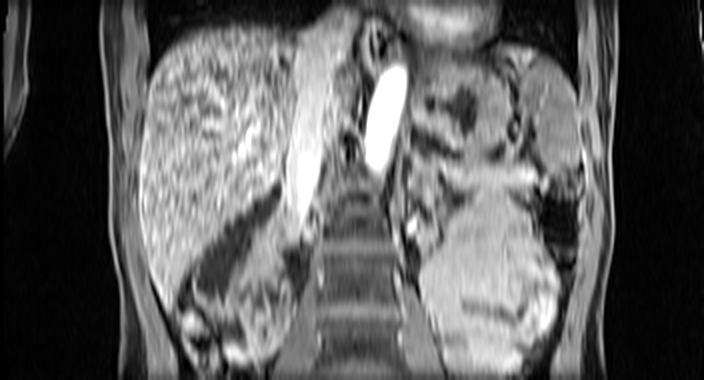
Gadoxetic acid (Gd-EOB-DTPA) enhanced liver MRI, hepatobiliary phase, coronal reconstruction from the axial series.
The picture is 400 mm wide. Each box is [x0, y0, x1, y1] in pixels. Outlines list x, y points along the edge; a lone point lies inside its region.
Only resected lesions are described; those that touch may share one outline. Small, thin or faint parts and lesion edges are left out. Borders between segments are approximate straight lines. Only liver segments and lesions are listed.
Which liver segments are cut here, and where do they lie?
Segment V lies at outline 144,132 289,132 283,167 275,178 259,178 257,188 237,207 237,215 221,215 219,230 197,244 195,262 181,281 174,305 162,304 140,230 138,175. Segment VIII: outline 191,26 272,26 273,35 289,43 289,51 293,54 289,77 297,80 289,131 144,131 154,69 177,42 186,40.
This slice passes through no resected lesion.